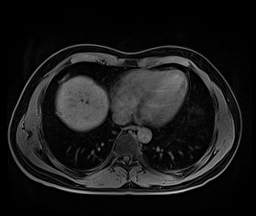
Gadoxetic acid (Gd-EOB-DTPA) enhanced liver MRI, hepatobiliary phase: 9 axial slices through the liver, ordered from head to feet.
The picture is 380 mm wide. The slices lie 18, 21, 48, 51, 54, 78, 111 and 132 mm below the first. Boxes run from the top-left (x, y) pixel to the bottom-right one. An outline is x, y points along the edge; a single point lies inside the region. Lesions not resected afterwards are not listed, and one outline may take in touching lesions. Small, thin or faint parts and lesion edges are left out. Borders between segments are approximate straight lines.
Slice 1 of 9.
Cuts the liver.
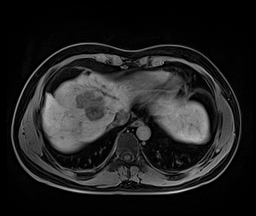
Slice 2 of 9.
Cuts the liver. Liver lesion 1 at (76, 93) to (103, 120), measuring 50 mm on this slice, darker than the surrounding parenchyma.
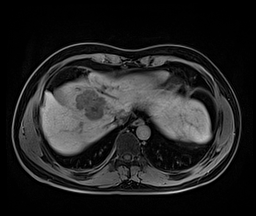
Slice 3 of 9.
Cuts the liver. Liver lesion 1 at (75, 90) to (105, 119), 51 mm across on this slice, hypointense relative to the liver.
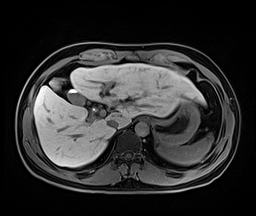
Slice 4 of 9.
Cuts the liver.
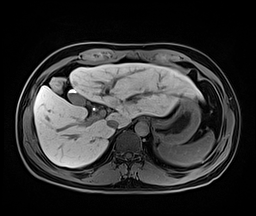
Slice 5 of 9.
Cuts the liver. Liver lesion 2 at (72, 81) to (77, 84), measuring 9 mm on this slice.
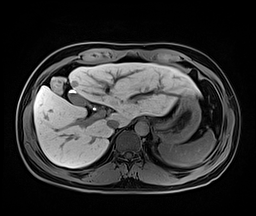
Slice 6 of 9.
Cuts the liver. Liver lesion 2 at (71, 80) to (78, 87), measuring 12 mm on this slice.
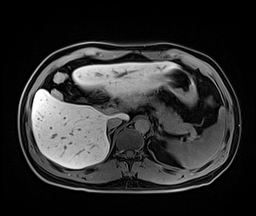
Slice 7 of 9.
Cuts the liver.
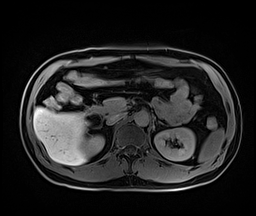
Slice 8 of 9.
Cuts segments 5 and 6.
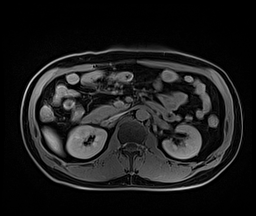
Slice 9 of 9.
Cuts the liver.
Impression: liver lesion 1, up to 51 mm across; liver lesion 2, up to 12 mm across; later resected.